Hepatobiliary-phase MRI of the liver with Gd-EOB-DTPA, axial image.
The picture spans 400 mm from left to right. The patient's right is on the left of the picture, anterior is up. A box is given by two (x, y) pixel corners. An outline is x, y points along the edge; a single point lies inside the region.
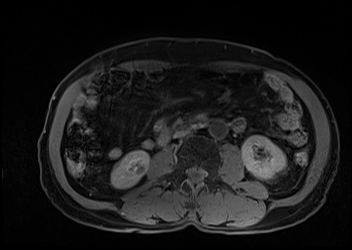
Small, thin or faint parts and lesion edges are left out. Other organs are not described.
Right back muscle group (paraspinal): (123, 187)-(188, 223). The left back muscle group (paraspinal) occupies (196, 189)-(263, 225).